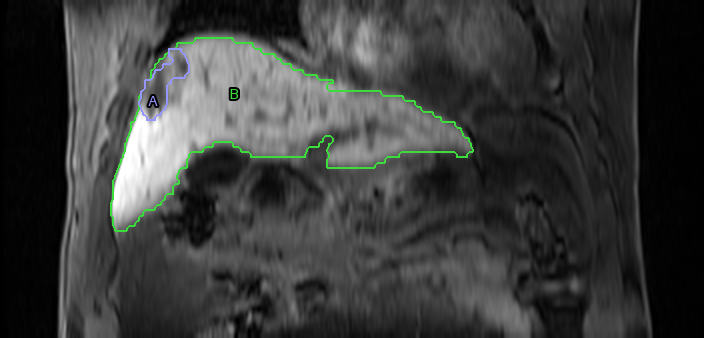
Liver MRI in the hepatobiliary phase after gadoxetic acid, coronal reformatted image, with lettered outlines.
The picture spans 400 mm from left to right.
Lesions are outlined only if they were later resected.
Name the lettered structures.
A: lesion (later resected)
B: liver